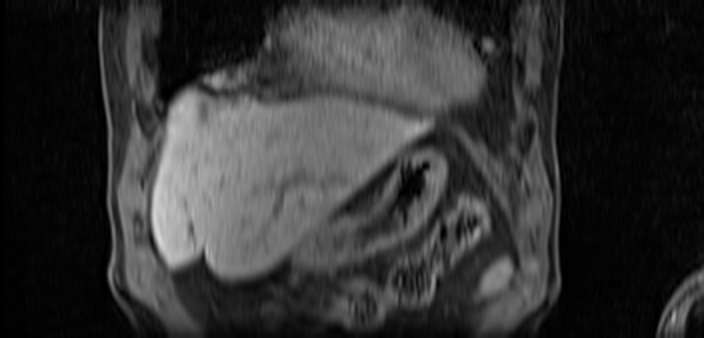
Liver MRI in the hepatobiliary phase after gadoxetic acid, coronal reconstruction from the axial series.
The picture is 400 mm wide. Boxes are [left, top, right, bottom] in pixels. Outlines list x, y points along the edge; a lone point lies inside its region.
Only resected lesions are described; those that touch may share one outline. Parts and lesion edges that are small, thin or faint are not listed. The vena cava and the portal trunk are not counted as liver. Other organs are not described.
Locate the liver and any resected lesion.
The liver lies at [150, 90, 433, 279].
No lesion that was later resected is cut by this slice.